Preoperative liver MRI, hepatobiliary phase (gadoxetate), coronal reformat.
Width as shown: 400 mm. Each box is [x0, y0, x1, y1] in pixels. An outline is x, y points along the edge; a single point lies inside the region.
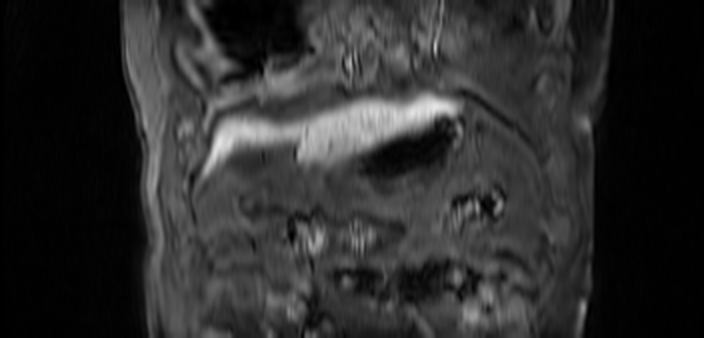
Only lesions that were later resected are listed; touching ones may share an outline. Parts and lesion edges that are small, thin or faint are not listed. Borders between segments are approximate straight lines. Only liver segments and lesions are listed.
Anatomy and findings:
- S2: [326, 95, 457, 116]
- S3: [298, 116, 433, 163]
- S4: [212, 121, 299, 157]
This slice passes through no resected lesion.